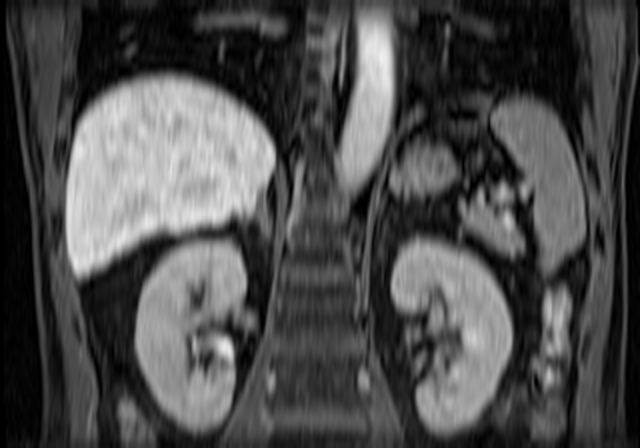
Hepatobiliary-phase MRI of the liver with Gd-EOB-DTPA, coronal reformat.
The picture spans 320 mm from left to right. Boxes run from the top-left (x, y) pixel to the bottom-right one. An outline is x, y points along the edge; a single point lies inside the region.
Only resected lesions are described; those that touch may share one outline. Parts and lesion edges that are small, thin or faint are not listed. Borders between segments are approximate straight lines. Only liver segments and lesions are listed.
Segment 6 lies at outline 68,188 257,189 257,194 253,208 247,209 244,216 229,216 222,230 189,230 186,237 143,237 138,251 117,251 110,265 103,265 100,272 85,272 81,279 68,264 64,243. Segment 7 lies at outline 121,77 192,77 195,84 210,84 213,91 232,98 243,112 251,113 271,141 273,166 265,187 69,188 68,162 78,120 90,99 99,91 110,91.